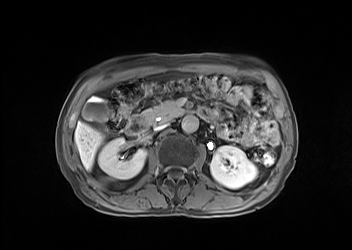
Gd-EOB-DTPA MRI, hepatobiliary phase, before liver resection, transverse slice.
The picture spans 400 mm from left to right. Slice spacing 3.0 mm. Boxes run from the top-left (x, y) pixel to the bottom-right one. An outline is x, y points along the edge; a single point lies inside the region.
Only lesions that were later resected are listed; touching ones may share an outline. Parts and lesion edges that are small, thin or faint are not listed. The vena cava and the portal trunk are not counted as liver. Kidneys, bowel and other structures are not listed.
Liver: (75, 123) to (101, 168). The right back muscle group (paraspinal) occupies (110, 184) to (172, 208). The left back muscle group (paraspinal) is seen at (180, 184) to (242, 208).
This slice passes through no resected lesion.